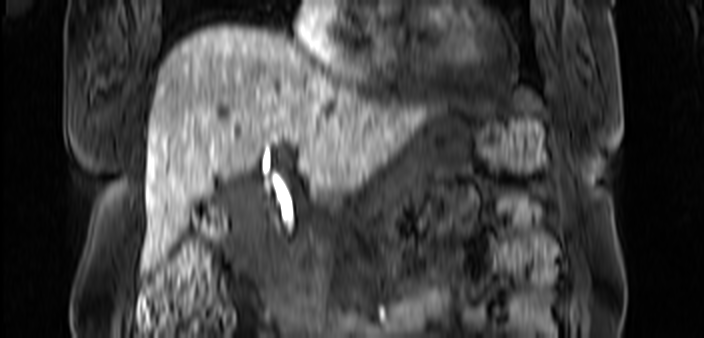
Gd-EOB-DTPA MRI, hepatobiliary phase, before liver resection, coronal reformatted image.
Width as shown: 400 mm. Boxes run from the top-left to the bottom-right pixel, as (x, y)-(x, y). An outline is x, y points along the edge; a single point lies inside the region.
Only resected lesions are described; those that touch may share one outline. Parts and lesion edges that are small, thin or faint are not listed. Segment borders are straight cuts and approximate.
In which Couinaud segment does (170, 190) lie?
Segment V.
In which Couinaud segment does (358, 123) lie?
Segment II.
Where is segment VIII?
Outline (195, 26) (205, 27) (205, 40) (199, 46) (211, 51) (181, 77) (198, 79) (199, 83) (191, 85) (193, 90) (217, 96) (217, 109) (225, 112) (235, 138) (223, 151) (239, 162) (146, 163) (146, 122) (158, 64) (168, 48).
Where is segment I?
Outline (310, 185) (316, 185) (319, 190) (323, 191) (324, 195) (340, 195) (341, 196) (341, 204) (340, 205) (331, 205) (328, 200) (315, 200) (314, 196) (312, 194) (310, 194).
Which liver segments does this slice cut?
Segments I, II, III, IV, V and VIII.
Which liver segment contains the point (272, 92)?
Segment IV.